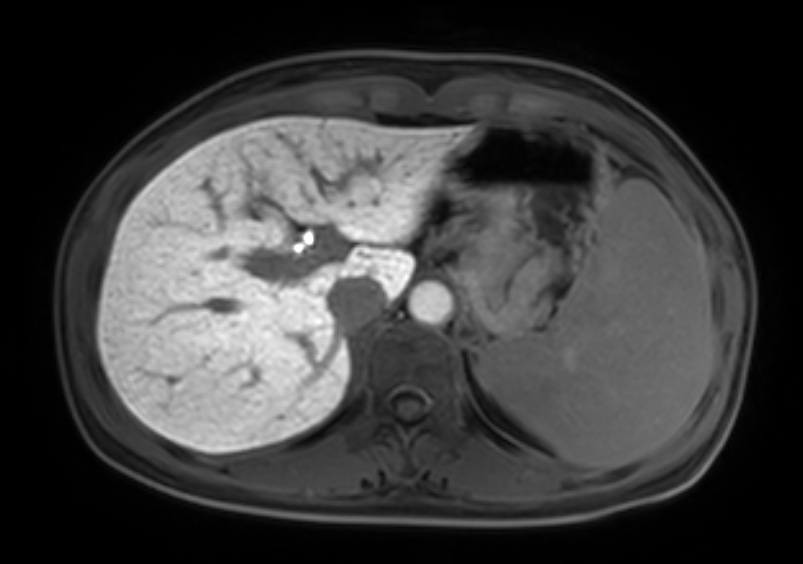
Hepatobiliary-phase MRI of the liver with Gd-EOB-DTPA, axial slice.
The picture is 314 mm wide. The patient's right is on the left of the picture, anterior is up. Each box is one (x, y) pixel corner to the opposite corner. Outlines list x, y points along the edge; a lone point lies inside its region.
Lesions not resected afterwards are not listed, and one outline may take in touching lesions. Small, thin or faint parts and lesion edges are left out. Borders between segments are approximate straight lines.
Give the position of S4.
Outline 284,116 313,117 332,221 281,217 191,151 223,132.
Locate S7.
Outline 268,306 325,306 334,337 348,359 346,381 334,407 317,422 281,439 221,451 179,442 130,409 104,364 101,312.
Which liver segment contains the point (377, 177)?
S3.
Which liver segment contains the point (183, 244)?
S8.
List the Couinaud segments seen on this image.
S1, S3, S4, S7 and S8.